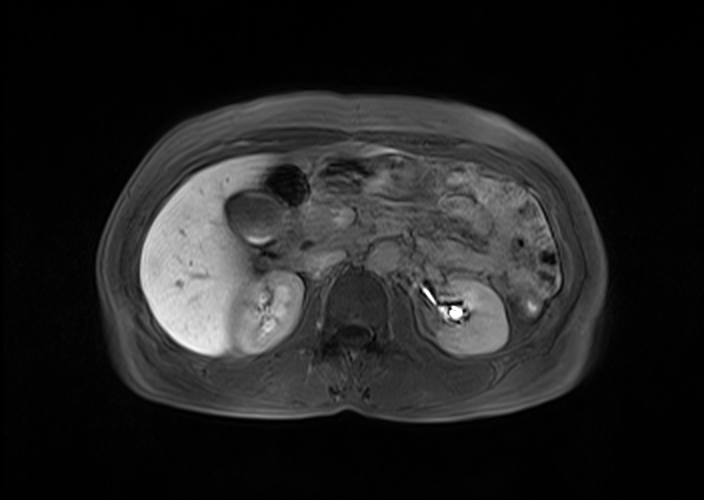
Hepatobiliary-phase MRI of the liver with Gd-EOB-DTPA, transverse slice.
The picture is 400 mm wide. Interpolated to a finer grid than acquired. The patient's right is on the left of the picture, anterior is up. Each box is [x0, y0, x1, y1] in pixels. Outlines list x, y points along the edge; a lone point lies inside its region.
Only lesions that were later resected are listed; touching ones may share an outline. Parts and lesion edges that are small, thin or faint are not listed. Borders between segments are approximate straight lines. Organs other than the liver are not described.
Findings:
- Segment 4: outline 260,156 265,156 267,161 259,170 257,177 249,185 240,187 231,193 212,169 218,164 225,164 242,158 259,158
- Segment 5: [142, 168, 245, 271]
- Segment 6: [142, 272, 245, 353]
This slice passes through no resected lesion.